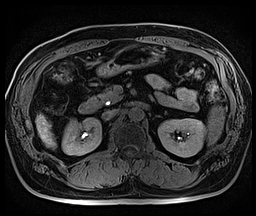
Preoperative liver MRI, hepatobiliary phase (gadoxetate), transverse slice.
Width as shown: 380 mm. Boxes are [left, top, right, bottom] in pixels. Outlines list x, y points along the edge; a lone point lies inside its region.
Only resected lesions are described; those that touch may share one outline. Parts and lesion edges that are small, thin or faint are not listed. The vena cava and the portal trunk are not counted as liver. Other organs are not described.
The liver lies at outline 39,115 41,115 49,124 48,130 51,133 53,140 55,143 55,145 53,147 47,146 40,136 36,124 36,119 37,116. The spleen lies at [208, 107, 221, 142]. The right back muscle group (paraspinal) lies at [69, 160, 128, 187]. Left back muscle group (paraspinal): [133, 161, 191, 187].